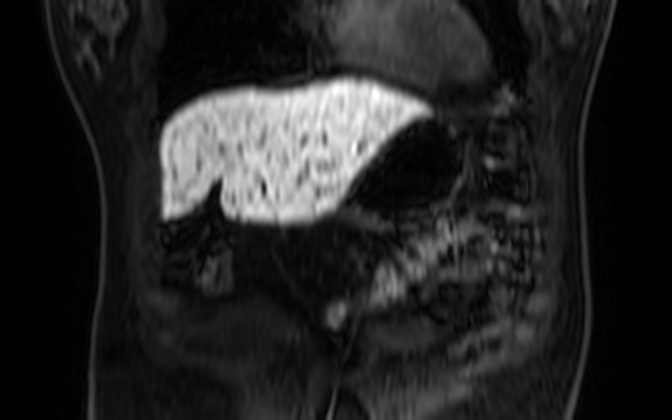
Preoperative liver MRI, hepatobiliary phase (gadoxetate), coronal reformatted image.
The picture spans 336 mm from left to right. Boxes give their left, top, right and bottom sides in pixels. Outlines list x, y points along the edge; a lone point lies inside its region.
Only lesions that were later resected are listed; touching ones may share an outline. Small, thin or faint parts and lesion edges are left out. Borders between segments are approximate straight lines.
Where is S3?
left=222, top=132, right=393, bottom=223.
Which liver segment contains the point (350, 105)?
S2.
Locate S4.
Outline (243, 88) (289, 92) (289, 98) (267, 131) (233, 157) (221, 179) (205, 193) (202, 203) (188, 215) (163, 215) (160, 209) (166, 202) (162, 198) (166, 173) (162, 137) (166, 125) (197, 100) (221, 92) (240, 92).
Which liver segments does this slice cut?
S2, S3 and S4.
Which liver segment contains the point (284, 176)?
S3.
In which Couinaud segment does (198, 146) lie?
S4.